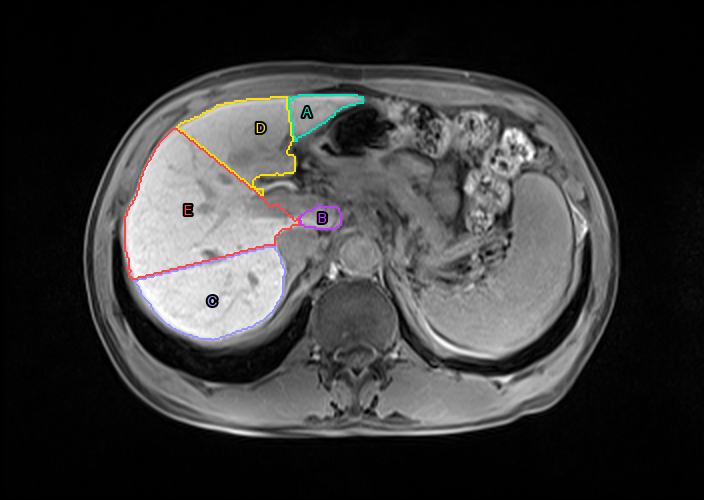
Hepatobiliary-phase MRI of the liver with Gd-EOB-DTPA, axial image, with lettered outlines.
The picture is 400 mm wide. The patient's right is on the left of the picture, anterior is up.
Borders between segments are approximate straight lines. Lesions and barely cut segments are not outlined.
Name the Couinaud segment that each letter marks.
A: S3
B: S1
C: S7
D: S4
E: S8